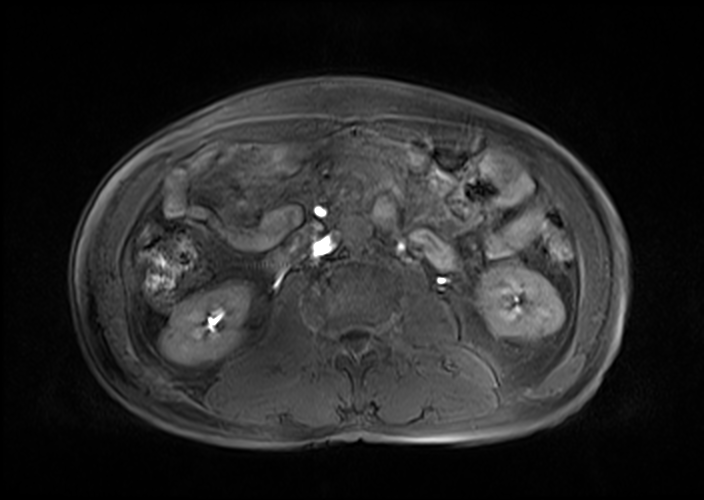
Gd-EOB-DTPA MRI, hepatobiliary phase, before liver resection, transverse slice.
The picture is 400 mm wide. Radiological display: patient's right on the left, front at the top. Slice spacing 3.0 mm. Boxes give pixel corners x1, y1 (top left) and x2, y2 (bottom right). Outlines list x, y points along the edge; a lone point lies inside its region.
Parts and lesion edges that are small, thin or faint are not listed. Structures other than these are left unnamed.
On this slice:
- Right back muscle group (paraspinal): (314, 403)
- Left back muscle group (paraspinal): (399, 400)